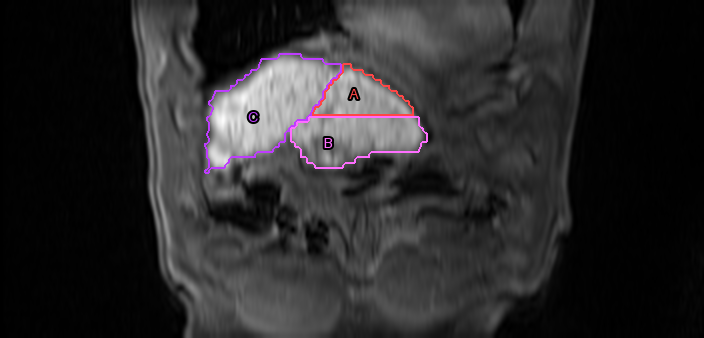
Hepatobiliary-phase MRI of the liver with Gd-EOB-DTPA, coronal reformat, with lettered outlines.
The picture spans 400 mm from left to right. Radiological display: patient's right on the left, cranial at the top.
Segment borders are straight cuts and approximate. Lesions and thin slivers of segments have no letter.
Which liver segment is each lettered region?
A: Couinaud segment II
B: Couinaud segment III
C: Couinaud segment IV